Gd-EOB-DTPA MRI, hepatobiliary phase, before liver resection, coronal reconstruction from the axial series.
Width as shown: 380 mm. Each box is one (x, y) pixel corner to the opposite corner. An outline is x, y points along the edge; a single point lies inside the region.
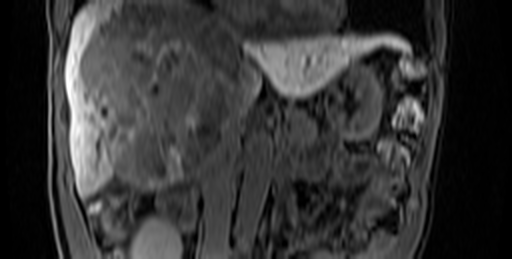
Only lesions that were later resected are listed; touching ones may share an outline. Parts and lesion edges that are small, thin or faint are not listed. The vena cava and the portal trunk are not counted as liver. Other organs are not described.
Anatomy and findings:
- Liver: outline 86,0 189,0 244,40 392,32 405,37 413,55 405,60 399,48 372,48 308,96 279,96 260,64 253,104 233,122 239,148 222,149 208,173 197,173 185,189 153,193 111,177 80,197 66,45
- Lesion: outline 124,0 189,0 239,41 241,112 231,130 239,148 222,149 185,189 126,189 102,140 116,110 87,92 80,75 92,37 120,15; 148 mm across on this slice; darker than the surrounding parenchyma